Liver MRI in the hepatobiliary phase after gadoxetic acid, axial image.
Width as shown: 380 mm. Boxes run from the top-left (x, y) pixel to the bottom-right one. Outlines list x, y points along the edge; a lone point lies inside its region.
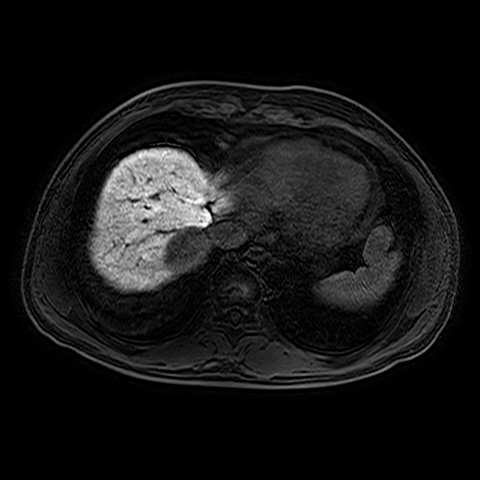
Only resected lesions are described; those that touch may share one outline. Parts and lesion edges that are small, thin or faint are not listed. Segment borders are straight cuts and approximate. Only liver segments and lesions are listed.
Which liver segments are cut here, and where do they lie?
S4: outline 151,149 171,149 185,153 206,175 208,200 203,207 209,213 209,219 128,158. S7: outline 206,229 208,246 204,262 189,273 177,274 149,288 123,289 114,285 100,270 92,253 92,250 96,249. S8 lies at outline 127,158 208,219 206,228 92,249 92,234 102,191 113,170. Lesion: outline 188,229 199,230 205,236 207,240 205,260 197,269 189,273 170,272 165,263 164,248 174,234, located in S7, measuring 41 mm on this slice, darker than the surrounding parenchyma.